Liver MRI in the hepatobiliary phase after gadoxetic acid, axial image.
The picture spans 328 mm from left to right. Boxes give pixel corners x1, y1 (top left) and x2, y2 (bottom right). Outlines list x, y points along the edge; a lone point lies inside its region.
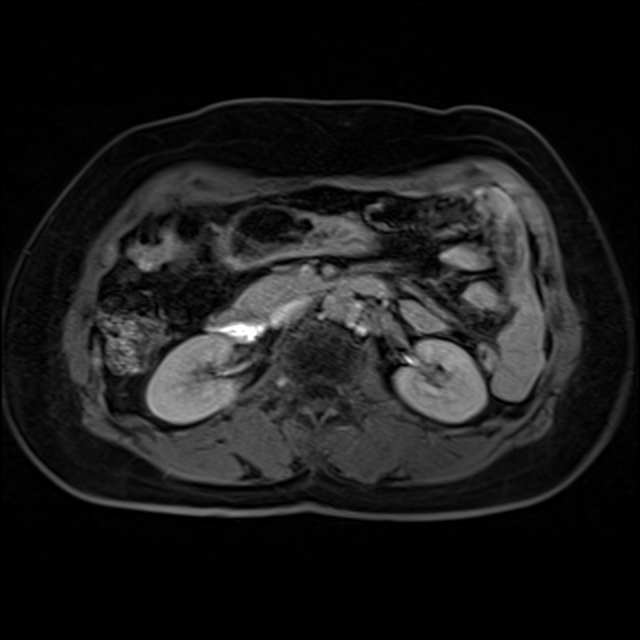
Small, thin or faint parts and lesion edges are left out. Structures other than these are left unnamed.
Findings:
- Right paraspinal muscle group (erector spinae): x1=156 y1=408 x2=303 y2=481
- Left paraspinal muscle group (erector spinae): x1=318 y1=418 x2=485 y2=483